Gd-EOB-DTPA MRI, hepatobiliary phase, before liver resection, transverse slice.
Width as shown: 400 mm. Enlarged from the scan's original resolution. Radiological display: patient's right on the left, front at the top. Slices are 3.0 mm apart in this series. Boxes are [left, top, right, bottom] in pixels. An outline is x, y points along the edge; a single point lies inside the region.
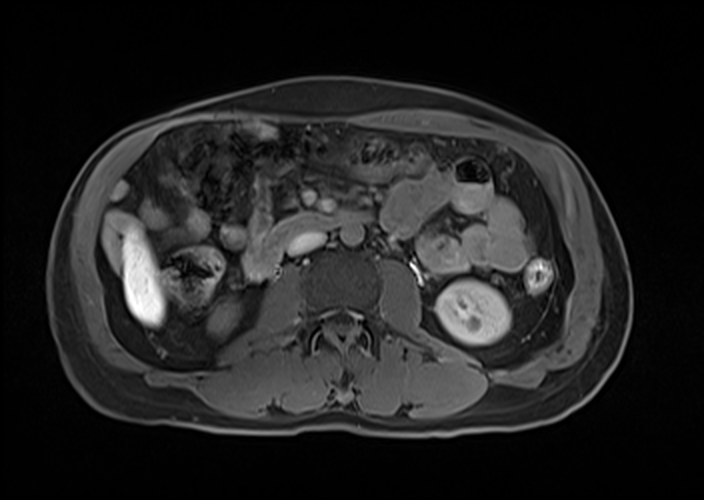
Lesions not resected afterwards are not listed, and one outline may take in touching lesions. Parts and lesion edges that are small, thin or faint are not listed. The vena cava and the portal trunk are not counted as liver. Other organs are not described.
The liver occupies [122, 230, 165, 325]. The right paraspinal muscle group lies at [200, 350, 337, 419]. The left paraspinal muscle group occupies [352, 344, 489, 419].